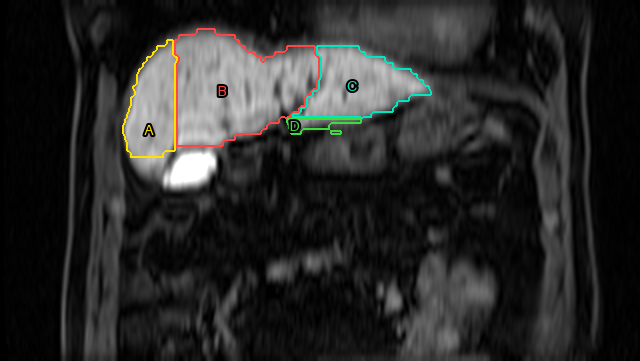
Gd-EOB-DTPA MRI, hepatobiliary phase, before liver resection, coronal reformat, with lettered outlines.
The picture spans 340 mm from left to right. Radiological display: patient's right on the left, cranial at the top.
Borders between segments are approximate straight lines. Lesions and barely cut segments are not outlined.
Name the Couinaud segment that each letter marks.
A: segment VIII
B: segment IV
C: segment II
D: segment III